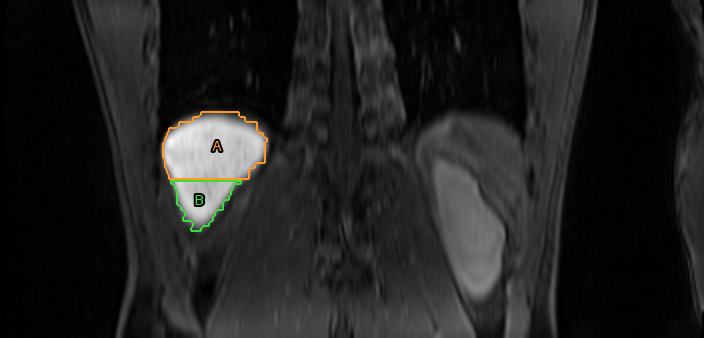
Hepatobiliary-phase MRI of the liver with Gd-EOB-DTPA, coronal reconstruction from the axial series, with lettered outlines.
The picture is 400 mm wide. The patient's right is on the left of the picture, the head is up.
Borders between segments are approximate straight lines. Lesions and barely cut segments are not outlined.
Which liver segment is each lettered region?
A: Couinaud segment VII
B: Couinaud segment VI